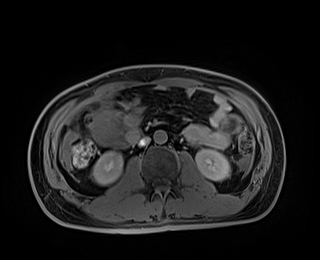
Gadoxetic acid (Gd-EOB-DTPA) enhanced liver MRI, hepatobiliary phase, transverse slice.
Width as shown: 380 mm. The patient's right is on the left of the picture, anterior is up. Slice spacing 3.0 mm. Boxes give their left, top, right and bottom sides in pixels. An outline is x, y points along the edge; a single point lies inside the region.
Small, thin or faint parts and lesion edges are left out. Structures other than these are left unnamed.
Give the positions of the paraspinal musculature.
The right paraspinal musculature is seen at left=85, top=195, right=160, bottom=221. The left paraspinal musculature occupies left=167, top=190, right=243, bottom=217.